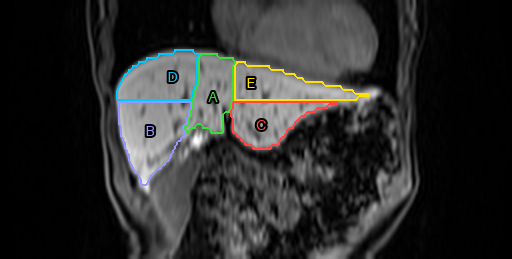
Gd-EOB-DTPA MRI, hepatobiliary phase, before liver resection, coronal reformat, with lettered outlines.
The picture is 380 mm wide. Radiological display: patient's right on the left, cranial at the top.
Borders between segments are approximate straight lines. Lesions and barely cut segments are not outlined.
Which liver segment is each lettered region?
A: Couinaud segment IV
B: Couinaud segment V
C: Couinaud segment III
D: Couinaud segment VIII
E: Couinaud segment II